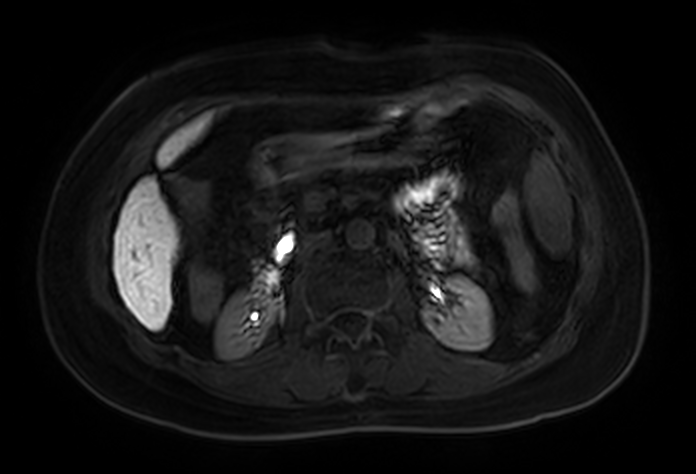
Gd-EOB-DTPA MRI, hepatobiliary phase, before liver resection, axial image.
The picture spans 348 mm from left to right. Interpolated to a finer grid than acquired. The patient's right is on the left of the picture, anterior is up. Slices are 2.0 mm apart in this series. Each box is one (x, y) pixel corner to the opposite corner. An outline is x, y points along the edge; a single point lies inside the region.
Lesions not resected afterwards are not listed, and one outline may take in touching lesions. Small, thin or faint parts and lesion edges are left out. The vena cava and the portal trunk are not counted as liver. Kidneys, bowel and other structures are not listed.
{"liver": "outline 146,176 155,178 159,199 173,222 177,238 169,260 171,303 165,321 155,329 142,323 128,307 114,271 116,232 122,210 132,190 and outline 206,110 211,110 213,112 213,117 207,124 207,127 199,134 199,137 193,143 190,143 181,153 178,153 167,165 158,165 156,163 158,152 168,141 168,138 171,138 178,130 185,128", "spleen": "outline 538,154 549,158 569,206 569,237 561,247 550,247 530,217 528,174", "right paraspinal muscle group": "outline 290,344 305,346 320,362 335,364 341,374 339,387 323,399 300,399 287,387 283,391 289,392 289,399 254,399 234,395 204,375 204,370 267,364", "left paraspinal muscle group": "outline 410,338 454,360 497,362 503,375 481,391 457,397 428,393 426,388 432,385 431,379 424,379 411,393 376,389 366,379 370,358 387,358 389,369 393,370 402,344"}